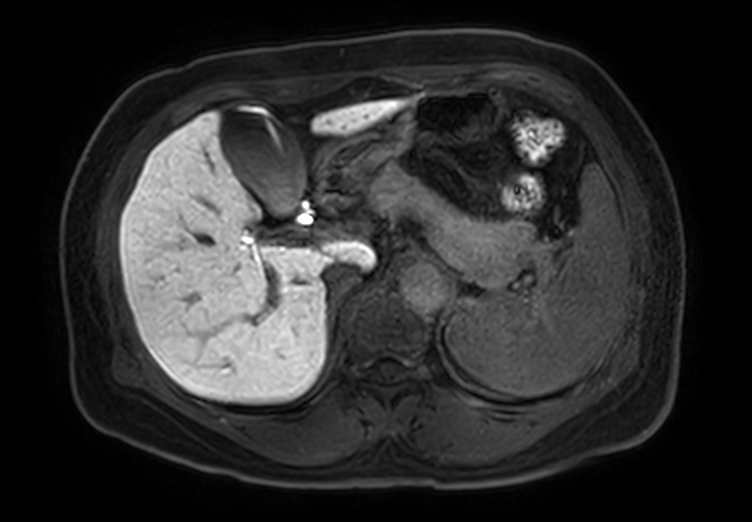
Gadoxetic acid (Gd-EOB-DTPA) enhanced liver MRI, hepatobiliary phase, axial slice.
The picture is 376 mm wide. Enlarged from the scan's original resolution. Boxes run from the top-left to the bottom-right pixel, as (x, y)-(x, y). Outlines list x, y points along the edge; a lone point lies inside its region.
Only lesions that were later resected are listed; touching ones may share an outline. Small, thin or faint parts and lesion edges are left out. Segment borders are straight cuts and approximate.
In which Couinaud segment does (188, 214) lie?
Couinaud segment V.
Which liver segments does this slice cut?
Couinaud segments I, III, V and VI.
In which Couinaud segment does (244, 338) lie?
Couinaud segment VI.